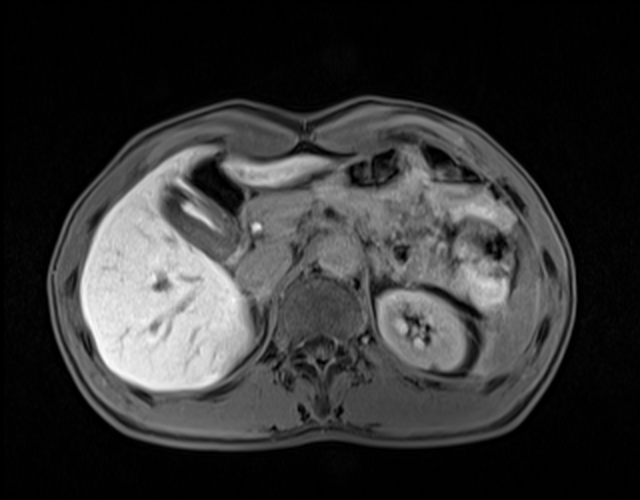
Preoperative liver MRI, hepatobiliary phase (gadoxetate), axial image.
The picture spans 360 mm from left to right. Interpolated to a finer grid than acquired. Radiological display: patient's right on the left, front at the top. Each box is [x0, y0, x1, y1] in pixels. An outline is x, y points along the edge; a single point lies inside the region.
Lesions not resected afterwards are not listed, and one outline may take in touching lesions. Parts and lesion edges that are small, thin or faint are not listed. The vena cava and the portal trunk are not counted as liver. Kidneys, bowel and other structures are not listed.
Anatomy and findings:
- Liver: [78, 144, 249, 391] and [220, 152, 337, 187]
- Spleen: outline 520,236 529,242 539,278 539,311 535,327 527,345 509,367 487,377 476,377 472,370 486,343 486,332 480,324 505,314 514,297 520,271 516,240